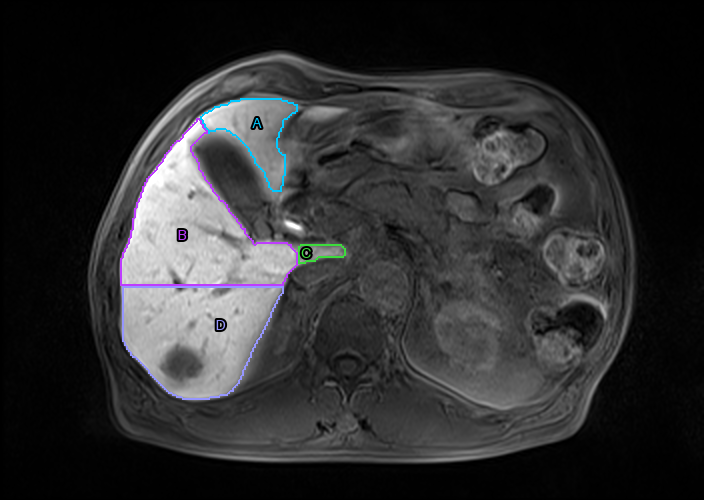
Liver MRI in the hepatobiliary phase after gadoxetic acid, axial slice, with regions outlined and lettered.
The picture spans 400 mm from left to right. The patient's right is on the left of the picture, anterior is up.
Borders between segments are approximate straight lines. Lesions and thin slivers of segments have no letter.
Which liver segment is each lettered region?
A: Couinaud segment IV
B: Couinaud segment V
C: Couinaud segment I
D: Couinaud segment VI